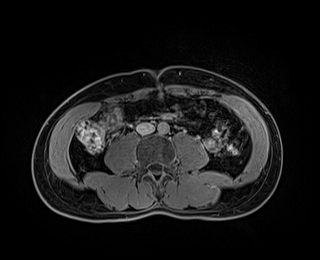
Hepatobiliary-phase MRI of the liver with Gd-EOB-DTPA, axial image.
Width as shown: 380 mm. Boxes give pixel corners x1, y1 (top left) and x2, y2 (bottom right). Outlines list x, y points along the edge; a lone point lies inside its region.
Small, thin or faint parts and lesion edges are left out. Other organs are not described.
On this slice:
- Right paraspinal muscle group: x1=97 y1=177 x2=153 y2=209
- Left paraspinal muscle group: x1=165 y1=176 x2=219 y2=206